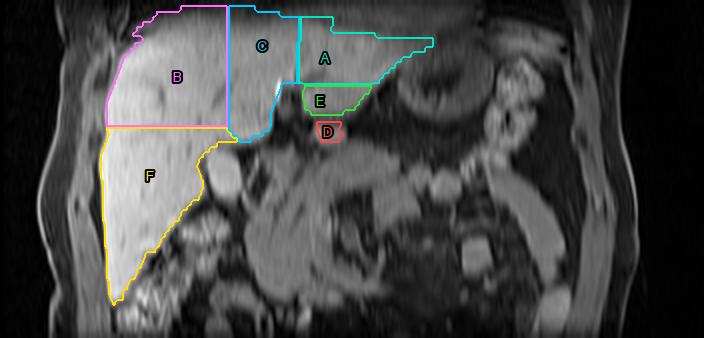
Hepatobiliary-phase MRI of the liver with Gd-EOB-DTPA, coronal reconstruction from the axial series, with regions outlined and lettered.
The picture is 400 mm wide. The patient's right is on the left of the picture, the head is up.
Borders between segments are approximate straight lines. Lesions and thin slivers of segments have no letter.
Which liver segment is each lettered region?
A: segment II
B: segment VIII
C: segment IV
D: segment I
E: segment III
F: segment V